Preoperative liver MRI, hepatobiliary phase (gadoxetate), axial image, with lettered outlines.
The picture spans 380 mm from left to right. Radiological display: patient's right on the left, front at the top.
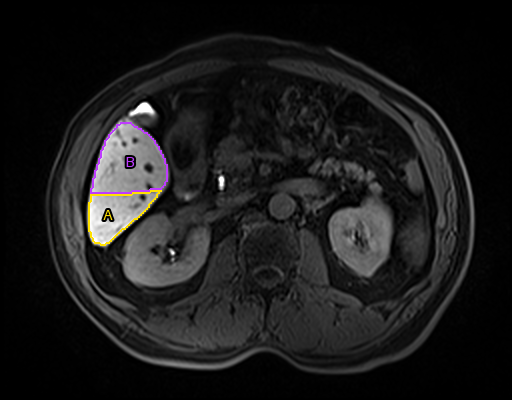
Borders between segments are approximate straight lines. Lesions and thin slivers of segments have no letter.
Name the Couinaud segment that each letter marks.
A: Couinaud segment VI
B: Couinaud segment V